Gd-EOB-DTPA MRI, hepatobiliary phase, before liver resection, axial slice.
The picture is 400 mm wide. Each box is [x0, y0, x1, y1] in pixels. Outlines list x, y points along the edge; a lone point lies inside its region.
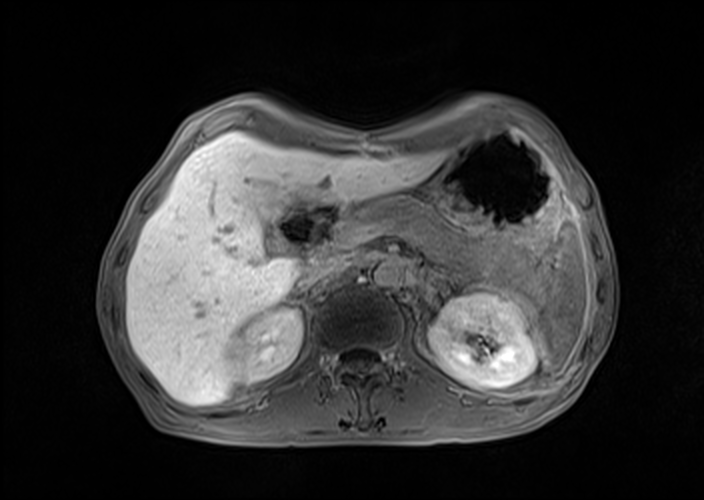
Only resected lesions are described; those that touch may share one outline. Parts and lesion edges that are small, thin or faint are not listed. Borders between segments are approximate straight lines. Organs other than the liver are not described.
S3 occupies [322, 148, 449, 203]. S4 is seen at outline 230,132 249,132 281,144 282,148 301,148 321,154 327,201 300,199 287,208 285,219 264,221 222,137. S5 is seen at outline 218,136 223,138 229,157 235,162 247,193 259,210 263,259 289,260 293,264 293,281 287,287 128,325 128,268 138,236 142,235 146,220 166,201 168,188 182,162. S6: outline 288,286 291,287 283,299 246,317 223,346 221,355 227,370 229,393 221,403 186,405 178,401 162,387 132,347 128,335 128,326 132,324.
No lesion that was later resected is cut by this slice.